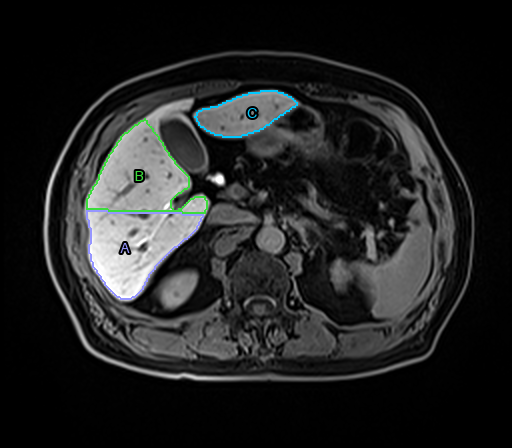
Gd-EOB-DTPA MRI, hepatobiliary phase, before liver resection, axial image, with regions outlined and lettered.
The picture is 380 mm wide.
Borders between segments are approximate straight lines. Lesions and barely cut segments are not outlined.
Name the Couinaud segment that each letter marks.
A: Couinaud segment VI
B: Couinaud segment V
C: Couinaud segment III